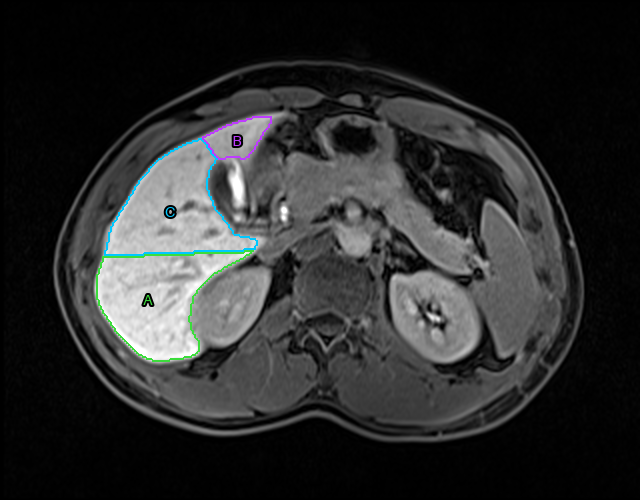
Gadoxetic acid (Gd-EOB-DTPA) enhanced liver MRI, hepatobiliary phase, axial slice, with lettered outlines.
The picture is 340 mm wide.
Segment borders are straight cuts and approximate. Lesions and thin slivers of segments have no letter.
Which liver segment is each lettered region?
A: segment 6
B: segment 4
C: segment 5